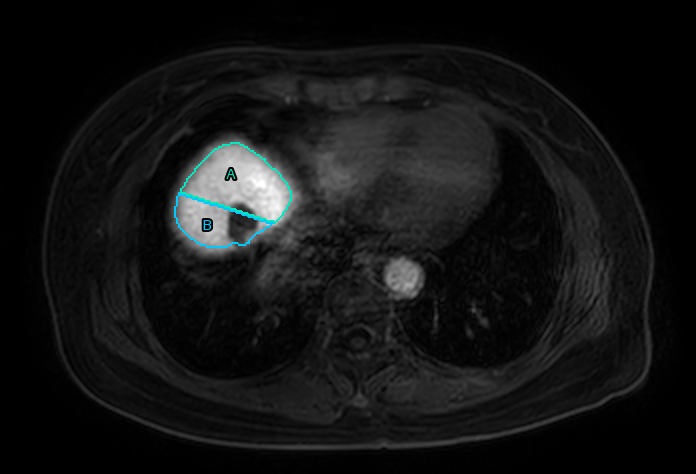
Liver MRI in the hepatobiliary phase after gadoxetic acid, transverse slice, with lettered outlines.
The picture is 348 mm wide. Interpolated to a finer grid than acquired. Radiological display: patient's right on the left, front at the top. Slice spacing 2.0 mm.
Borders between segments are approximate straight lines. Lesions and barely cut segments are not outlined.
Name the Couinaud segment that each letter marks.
A: segment 4
B: segment 8